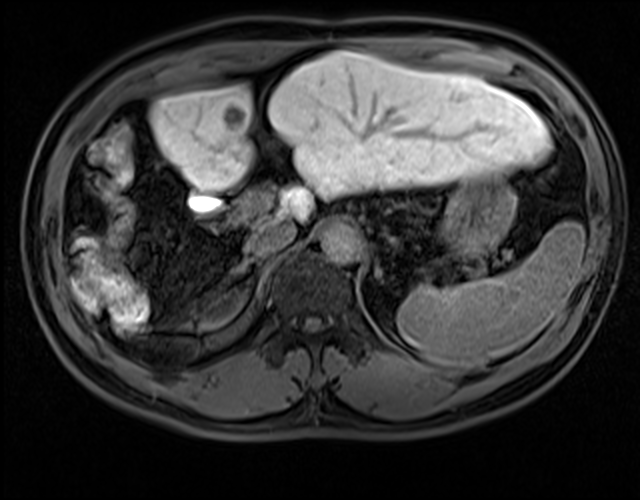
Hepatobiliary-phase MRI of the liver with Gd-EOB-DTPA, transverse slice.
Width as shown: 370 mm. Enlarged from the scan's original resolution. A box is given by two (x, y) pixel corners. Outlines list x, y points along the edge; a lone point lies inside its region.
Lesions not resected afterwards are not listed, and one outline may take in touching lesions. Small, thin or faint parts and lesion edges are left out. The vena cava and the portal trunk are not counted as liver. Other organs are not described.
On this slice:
- Liver: outline (234, 86) (247, 88) (251, 96) (251, 113) (243, 130) (243, 135) (251, 142) (251, 161) (229, 185) (200, 187) (190, 181) (164, 151) (156, 131) (156, 106) (168, 98) and outline (334, 52) (371, 56) (422, 74) (475, 78) (527, 106) (545, 130) (547, 147) (531, 161) (445, 181) (370, 185) (322, 195) (298, 171) (296, 148) (272, 125) (268, 108) (278, 86) (294, 70) and outline (292, 188) (305, 188) (313, 198) (313, 209) (305, 221) (282, 211) (282, 196)
- Spleen: outline (566, 224) (579, 228) (581, 263) (571, 289) (531, 333) (505, 347) (465, 357) (432, 355) (406, 335) (400, 310) (410, 296) (447, 292) (448, 288) (468, 284) (499, 284) (527, 266) (546, 236)
- Focal liver lesion: outline (228, 102) (237, 104) (245, 110) (245, 127) (235, 133) (226, 129) (226, 124) (222, 119) (222, 110) (228, 105); measuring 19 mm on this slice; hypointense relative to the liver